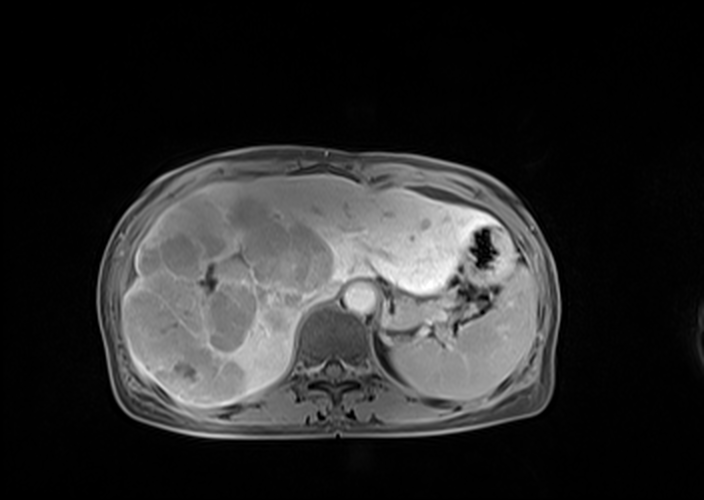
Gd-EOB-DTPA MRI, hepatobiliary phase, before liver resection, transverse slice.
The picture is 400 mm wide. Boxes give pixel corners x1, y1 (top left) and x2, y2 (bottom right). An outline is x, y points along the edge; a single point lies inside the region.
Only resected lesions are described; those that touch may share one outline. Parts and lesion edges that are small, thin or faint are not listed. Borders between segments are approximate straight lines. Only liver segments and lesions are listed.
{"segment I": "outline 346,258 361,258 369,262 377,275 373,277 366,277 365,275 363,277 352,277 347,281 332,281 332,272 336,264", "segment II": "outline 390,188 481,210 499,220 499,225 482,225 471,232 471,239 457,262 457,273 443,289 431,295 414,295 376,273 369,261 358,257 380,194", "segment IV": "outline 320,174 345,178 381,192 357,257 338,259 316,183 316,176", "segment VII": "outline 134,258 305,314 295,324 291,359 281,377 227,405 213,409 182,409 169,393 140,373 122,339 122,296 138,277", "segment VIII": "outline 298,176 315,176 339,260 331,272 331,283 305,304 305,313 134,257 138,244 156,218 194,190 212,182 255,182 258,178", "hepatic lesion": "outline 250,184 277,190 283,215 311,228 333,248 337,271 323,291 291,314 289,357 273,381 225,403 190,407 150,381 128,349 124,308 140,275 136,250 178,200 200,192 229,196; located in segments VII and VIII; 134 mm across on this slice"}